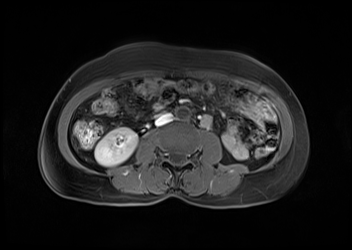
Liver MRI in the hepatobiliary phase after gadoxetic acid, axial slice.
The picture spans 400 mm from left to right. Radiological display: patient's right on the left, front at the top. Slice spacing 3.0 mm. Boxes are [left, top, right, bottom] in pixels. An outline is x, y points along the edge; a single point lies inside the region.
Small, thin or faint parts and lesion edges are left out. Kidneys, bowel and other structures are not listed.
Right paraspinal muscle group: [112, 166, 169, 192]. The left paraspinal muscle group occupies [183, 166, 240, 194].